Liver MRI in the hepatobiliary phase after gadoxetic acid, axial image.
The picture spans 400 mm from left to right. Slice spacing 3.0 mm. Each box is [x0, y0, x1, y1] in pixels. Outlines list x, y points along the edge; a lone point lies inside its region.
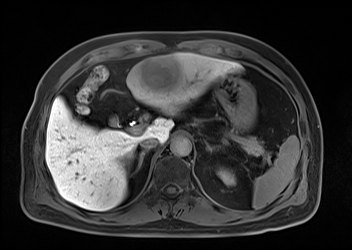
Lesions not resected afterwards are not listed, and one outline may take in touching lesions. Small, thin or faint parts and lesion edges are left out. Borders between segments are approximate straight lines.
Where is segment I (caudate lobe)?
Outline 156,118 170,119 173,122 173,125 164,143 161,143 157,138 153,137 144,138 139,141 137,137 140,137.
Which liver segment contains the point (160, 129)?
Segment I (caudate lobe).
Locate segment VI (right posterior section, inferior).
Outline 118,155 130,155 125,159 127,193 116,206 102,211 89,210 65,199 59,193 45,160.
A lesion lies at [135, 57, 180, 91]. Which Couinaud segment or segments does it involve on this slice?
Segment III.
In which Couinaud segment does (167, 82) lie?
Segment III (left lateral section, inferior).
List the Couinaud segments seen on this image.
Segments I, III, V and VI.
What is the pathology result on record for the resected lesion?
Hepatocellular carcinoma.